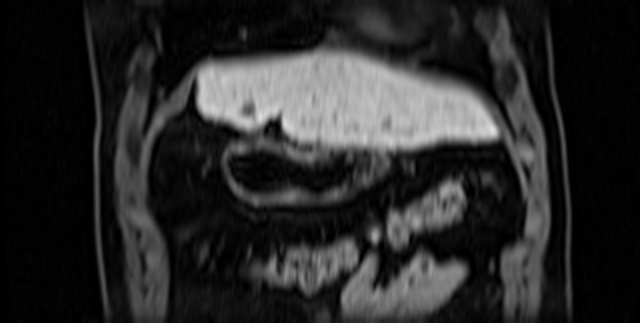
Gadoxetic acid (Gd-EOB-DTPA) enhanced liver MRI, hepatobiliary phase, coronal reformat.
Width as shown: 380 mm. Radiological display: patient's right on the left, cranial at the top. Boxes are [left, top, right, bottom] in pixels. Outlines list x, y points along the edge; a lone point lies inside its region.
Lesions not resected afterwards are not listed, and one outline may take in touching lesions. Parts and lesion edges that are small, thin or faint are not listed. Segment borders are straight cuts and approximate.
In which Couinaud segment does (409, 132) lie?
Segment III.
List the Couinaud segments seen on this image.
Segments II, III and IV.
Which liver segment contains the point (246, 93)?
Segment IV.